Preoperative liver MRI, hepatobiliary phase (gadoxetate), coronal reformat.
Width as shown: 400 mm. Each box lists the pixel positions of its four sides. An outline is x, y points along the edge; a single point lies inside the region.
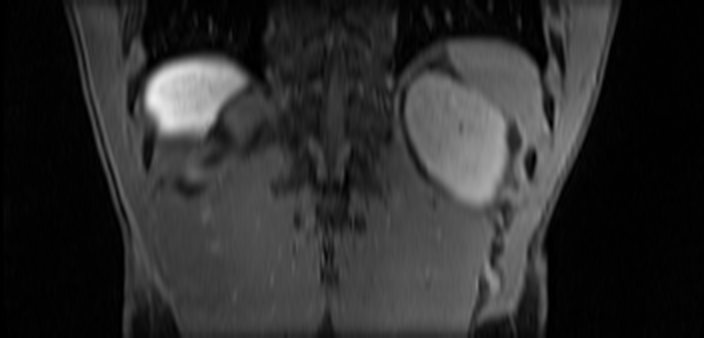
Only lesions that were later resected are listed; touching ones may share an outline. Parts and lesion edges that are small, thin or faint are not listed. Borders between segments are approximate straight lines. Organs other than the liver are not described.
Segment VI (right posterior section, inferior) is seen at outline (150, 111) (215, 111) (215, 114) (204, 136) (163, 136) (160, 122) (154, 120). Segment VII (right posterior section, superior) is seen at outline (173, 58) (218, 58) (221, 63) (236, 63) (243, 70) (241, 88) (233, 89) (218, 110) (145, 110) (144, 85) (150, 85) (152, 75) (166, 69).
No lesion that was later resected is cut by this slice.